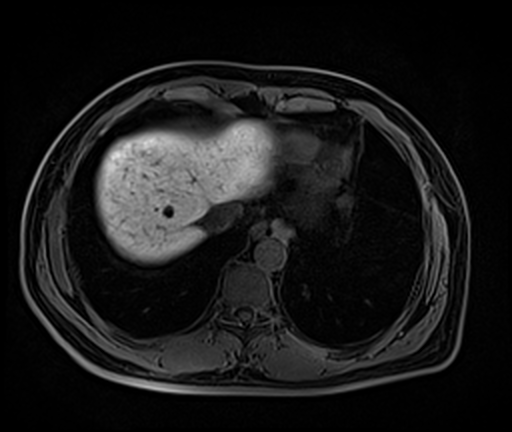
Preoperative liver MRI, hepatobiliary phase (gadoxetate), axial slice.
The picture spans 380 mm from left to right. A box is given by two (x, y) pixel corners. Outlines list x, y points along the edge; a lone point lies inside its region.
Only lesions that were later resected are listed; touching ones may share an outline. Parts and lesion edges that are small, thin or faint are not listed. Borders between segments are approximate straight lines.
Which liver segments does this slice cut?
Segments II, IV, VII and VIII.
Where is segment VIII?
Outline (104, 160) (193, 204) (205, 213) (193, 222) (193, 227) (116, 243) (106, 229) (98, 205) (98, 178).
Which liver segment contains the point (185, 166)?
Segment IV.